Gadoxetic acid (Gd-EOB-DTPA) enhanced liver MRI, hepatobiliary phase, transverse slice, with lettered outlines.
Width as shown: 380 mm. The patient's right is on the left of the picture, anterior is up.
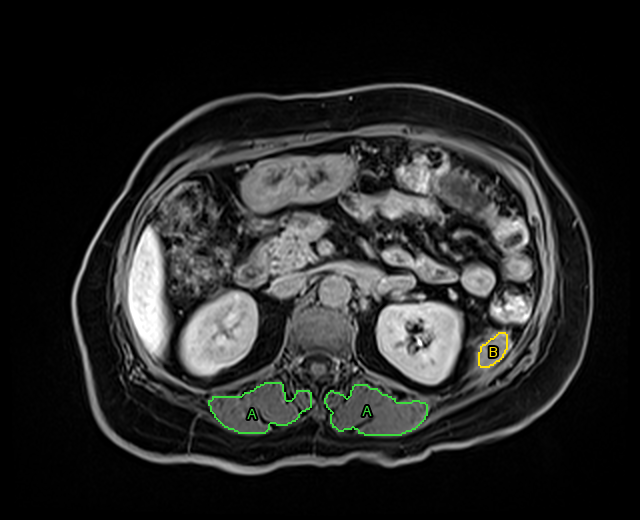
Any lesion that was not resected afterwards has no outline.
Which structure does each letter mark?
A: paraspinal musculature
B: spleen